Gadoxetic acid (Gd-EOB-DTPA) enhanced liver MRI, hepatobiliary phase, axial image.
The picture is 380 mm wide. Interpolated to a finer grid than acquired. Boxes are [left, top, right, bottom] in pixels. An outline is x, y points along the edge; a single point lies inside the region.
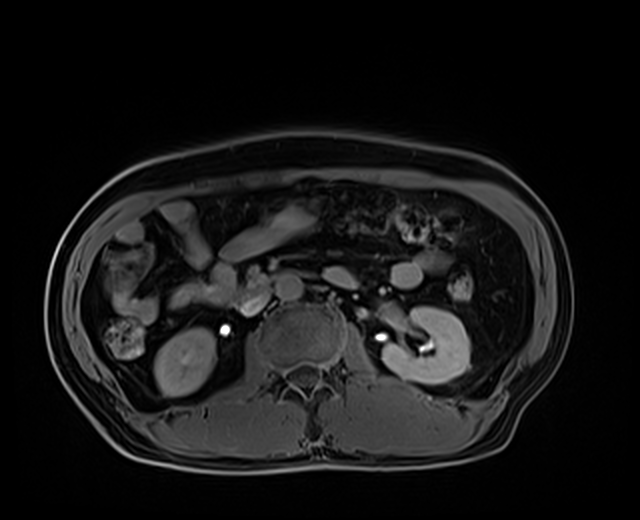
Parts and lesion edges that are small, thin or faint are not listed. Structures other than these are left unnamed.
The right paraspinal muscle group (erector spinae) occupies [174, 402, 303, 457]. Left paraspinal muscle group (erector spinae): [318, 388, 461, 453].